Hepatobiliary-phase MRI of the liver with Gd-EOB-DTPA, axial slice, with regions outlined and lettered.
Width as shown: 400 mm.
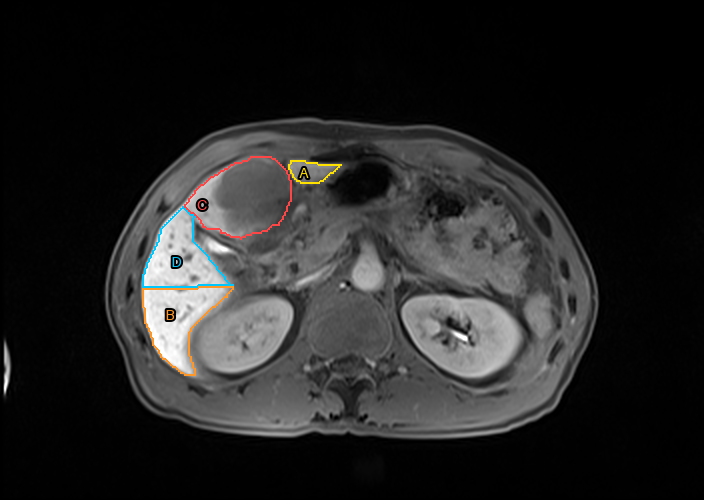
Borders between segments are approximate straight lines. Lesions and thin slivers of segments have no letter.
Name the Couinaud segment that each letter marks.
A: segment III
B: segment VI
C: segment IV
D: segment V